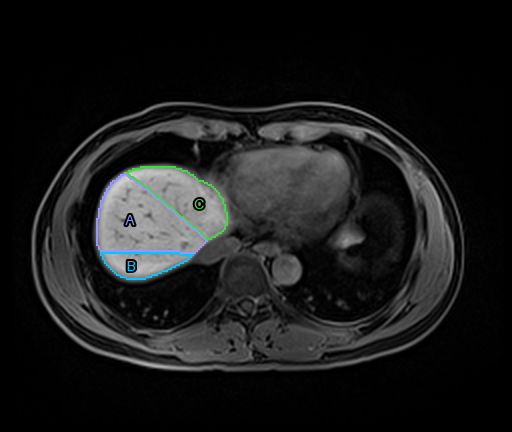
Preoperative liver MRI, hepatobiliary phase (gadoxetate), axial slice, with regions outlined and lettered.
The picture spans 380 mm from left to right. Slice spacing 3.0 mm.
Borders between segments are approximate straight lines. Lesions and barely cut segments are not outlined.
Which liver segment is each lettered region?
A: segment VIII
B: segment VII
C: segment IV